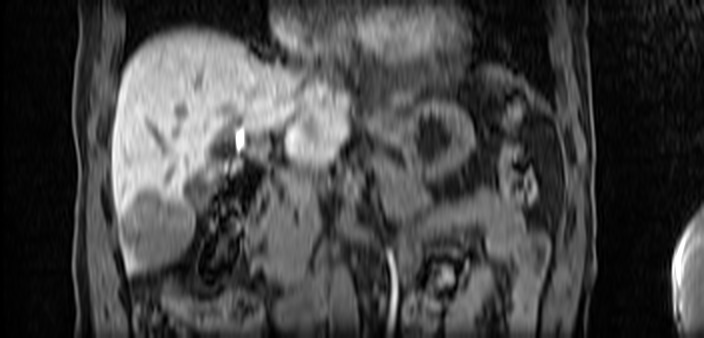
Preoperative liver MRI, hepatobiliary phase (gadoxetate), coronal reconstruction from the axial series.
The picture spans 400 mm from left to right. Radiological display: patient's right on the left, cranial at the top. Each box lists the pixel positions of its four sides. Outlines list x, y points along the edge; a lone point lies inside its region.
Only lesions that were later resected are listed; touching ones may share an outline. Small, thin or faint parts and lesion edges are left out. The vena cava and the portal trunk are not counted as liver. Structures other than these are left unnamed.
The liver is seen at outline (167, 26) (210, 26) (213, 32) (244, 42) (267, 69) (286, 69) (309, 79) (332, 79) (347, 96) (349, 130) (335, 162) (326, 168) (291, 168) (288, 152) (205, 152) (207, 162) (193, 168) (187, 175) (189, 183) (183, 186) (183, 199) (191, 202) (195, 217) (189, 246) (156, 268) (137, 268) (129, 279) (112, 194) (116, 101) (130, 54). The lesion occupies outline (141, 185) (160, 190) (161, 201) (188, 211) (195, 223) (185, 252) (177, 252) (174, 258) (167, 258) (156, 268) (141, 268) (138, 263) (133, 263) (122, 236) (124, 212) (130, 209) (130, 202), 48 mm across on this slice, hypointense to the surrounding liver.